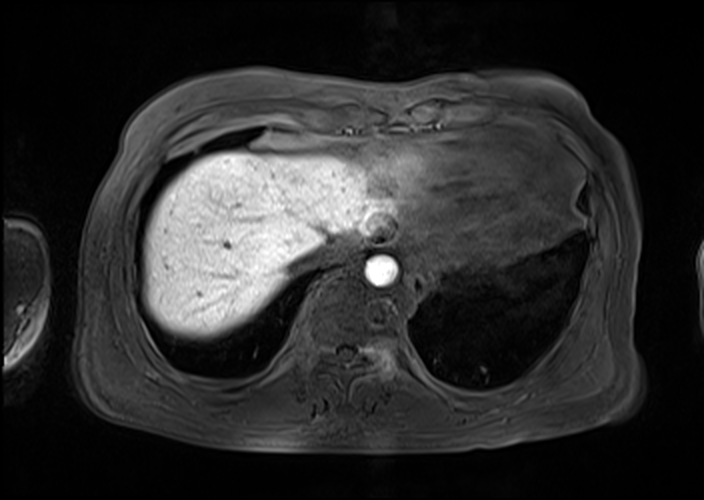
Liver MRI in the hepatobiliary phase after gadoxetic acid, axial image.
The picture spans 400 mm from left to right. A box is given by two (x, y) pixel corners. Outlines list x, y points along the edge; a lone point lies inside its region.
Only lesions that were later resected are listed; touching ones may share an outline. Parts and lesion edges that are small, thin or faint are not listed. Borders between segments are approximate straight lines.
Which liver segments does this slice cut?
S2, S4, S7 and S8.
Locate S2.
(334, 154)-(421, 233).
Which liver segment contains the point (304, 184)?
S4.
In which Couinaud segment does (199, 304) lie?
S7.
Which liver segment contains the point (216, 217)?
S8.